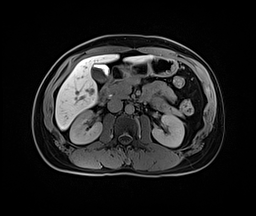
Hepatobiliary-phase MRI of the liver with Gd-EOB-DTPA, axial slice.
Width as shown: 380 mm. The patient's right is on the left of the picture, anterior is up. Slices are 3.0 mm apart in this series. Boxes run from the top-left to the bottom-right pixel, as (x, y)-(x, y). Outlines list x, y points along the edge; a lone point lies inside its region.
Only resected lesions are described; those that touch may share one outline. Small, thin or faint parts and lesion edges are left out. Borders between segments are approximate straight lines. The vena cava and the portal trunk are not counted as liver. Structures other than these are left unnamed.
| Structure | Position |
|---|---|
| liver | outline (109, 54) (115, 54) (118, 57) (105, 62) (95, 61) (90, 68) (90, 75) (96, 85) (95, 102) (91, 106) (87, 107) (79, 112) (66, 128) (60, 128) (56, 120) (56, 100) (61, 86) (77, 64) (82, 60) (95, 56) and outline (142, 55) (151, 55) (152, 57) (151, 58) (149, 58) (142, 62) (139, 62) (138, 63) (132, 62) (131, 61) (128, 61) (127, 60) (125, 60) (124, 59) (127, 57) (131, 57) (132, 56) (141, 56) |
| right back muscle group (paraspinal) | outline (78, 149) (88, 151) (106, 149) (111, 152) (121, 150) (123, 152) (122, 162) (117, 167) (110, 167) (103, 164) (102, 164) (99, 168) (79, 166) (74, 163) (70, 158) (70, 155) |
| left back muscle group (paraspinal) | outline (140, 150) (142, 150) (144, 153) (167, 151) (175, 154) (178, 157) (178, 159) (173, 165) (165, 168) (134, 168) (133, 161) (129, 154) (129, 152) (133, 151) (135, 154) (137, 152) (138, 153) |
| liver lesion | outline (91, 88) (93, 88) (94, 89) (94, 93) (93, 94) (90, 94) (89, 93) (89, 90); located in segment V; 11 mm across on this slice; hypointense to the surrounding liver |